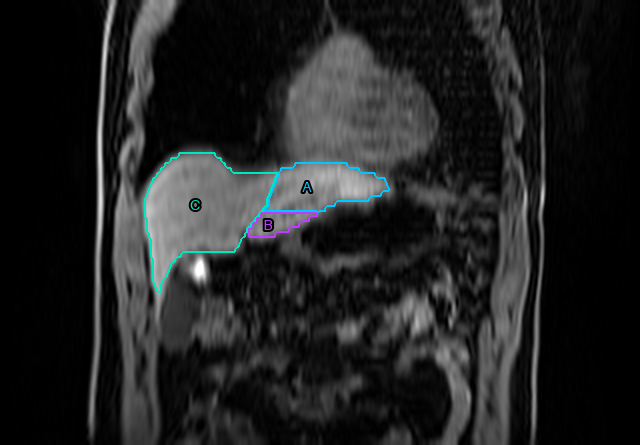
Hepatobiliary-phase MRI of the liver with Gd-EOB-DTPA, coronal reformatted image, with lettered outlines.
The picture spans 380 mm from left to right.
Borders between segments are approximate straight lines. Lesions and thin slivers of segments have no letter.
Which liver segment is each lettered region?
A: segment 2
B: segment 3
C: segment 4